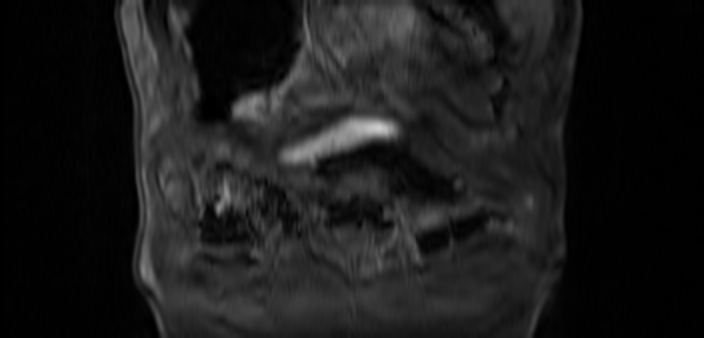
Preoperative liver MRI, hepatobiliary phase (gadoxetate), coronal reconstruction from the axial series.
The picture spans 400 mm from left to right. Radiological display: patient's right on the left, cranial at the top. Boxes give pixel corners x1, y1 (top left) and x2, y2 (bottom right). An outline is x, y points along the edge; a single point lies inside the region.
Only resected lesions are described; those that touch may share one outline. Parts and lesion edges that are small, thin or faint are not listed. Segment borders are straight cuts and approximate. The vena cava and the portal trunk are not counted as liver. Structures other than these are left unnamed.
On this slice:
- Liver: outline 355,116 388,116 395,122 397,130 390,136 371,136 368,142 360,142 358,147 323,152 321,157 286,157 298,143 310,143 313,137 322,137 333,127 340,127 343,121 353,121
No resected lesion lies on this slice.